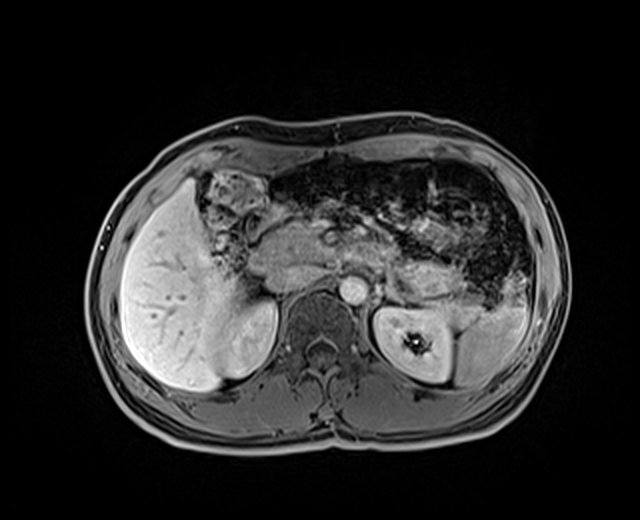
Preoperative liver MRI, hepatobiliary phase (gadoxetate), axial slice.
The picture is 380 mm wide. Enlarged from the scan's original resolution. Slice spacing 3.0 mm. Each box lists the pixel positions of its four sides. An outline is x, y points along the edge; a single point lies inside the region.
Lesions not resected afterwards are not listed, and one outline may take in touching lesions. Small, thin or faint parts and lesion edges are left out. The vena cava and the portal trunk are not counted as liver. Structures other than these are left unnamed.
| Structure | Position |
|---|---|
| liver | left=118, top=178, right=229, bottom=391 |
| spleen | left=456, top=304, right=523, bottom=385 |
| right paraspinal muscle group (erector spinae) | left=192, top=374, right=321, bottom=431 |
| left paraspinal muscle group (erector spinae) | left=330, top=378, right=457, bottom=429 |
This slice passes through no resected lesion.